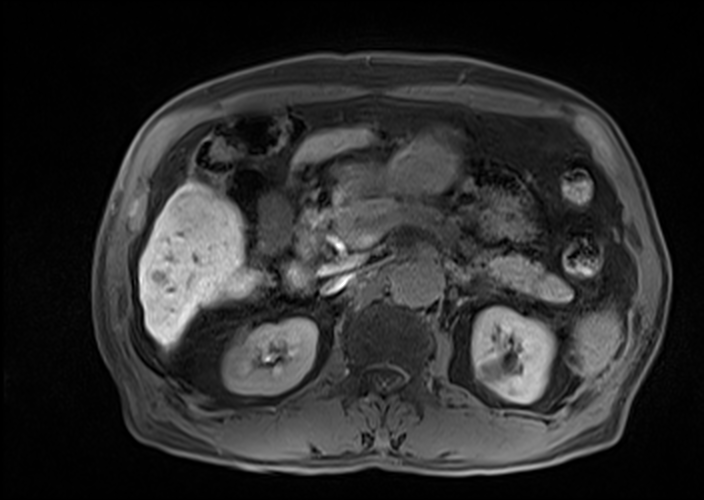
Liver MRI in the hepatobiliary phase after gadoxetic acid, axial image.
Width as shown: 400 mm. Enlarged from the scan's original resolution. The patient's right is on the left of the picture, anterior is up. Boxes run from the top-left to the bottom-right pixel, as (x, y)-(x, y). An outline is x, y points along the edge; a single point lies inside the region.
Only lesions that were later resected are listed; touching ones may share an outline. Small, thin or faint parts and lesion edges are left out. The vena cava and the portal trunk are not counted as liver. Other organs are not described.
The liver occupies outline (188, 184) (203, 186) (218, 200) (237, 210) (241, 218) (241, 267) (257, 270) (261, 279) (239, 297) (224, 293) (207, 303) (200, 303) (175, 341) (164, 345) (150, 333) (144, 321) (140, 262) (156, 220) (168, 200) and outline (356, 128) (369, 130) (369, 143) (361, 147) (344, 147) (317, 163) (306, 165) (301, 171) (292, 171) (292, 158) (306, 140) (316, 134) and point (327, 269). The spleen lies at outline (600, 312) (613, 312) (615, 341) (605, 363) (588, 373) (582, 369) (580, 354) (576, 353) (576, 332) (592, 314). Right paraspinal muscle group: outline (314, 400) (333, 400) (340, 410) (356, 406) (373, 410) (373, 427) (359, 436) (357, 451) (320, 453) (312, 443) (305, 453) (256, 453) (232, 447) (216, 435) (218, 424) (238, 416) (271, 414) (282, 408) (307, 406). The left paraspinal muscle group lies at outline (424, 406) (459, 408) (488, 420) (521, 420) (523, 416) (543, 422) (547, 435) (529, 451) (501, 457) (402, 453) (398, 448) (406, 436) (398, 433) (394, 439) (386, 420) (396, 408) (419, 418).